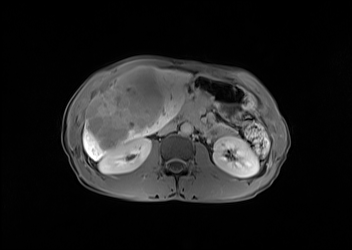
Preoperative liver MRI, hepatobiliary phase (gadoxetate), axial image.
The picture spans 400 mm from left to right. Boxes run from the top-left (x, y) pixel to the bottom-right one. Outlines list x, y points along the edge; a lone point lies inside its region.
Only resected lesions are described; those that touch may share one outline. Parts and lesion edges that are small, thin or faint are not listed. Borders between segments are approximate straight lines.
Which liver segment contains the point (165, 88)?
Segment IV.
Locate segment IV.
Outline 139,67 180,70 193,74 183,88 183,104 173,118 165,125 131,70.
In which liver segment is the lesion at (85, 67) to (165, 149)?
Segments IV, V and VI.
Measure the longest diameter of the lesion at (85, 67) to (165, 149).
About 106 mm.
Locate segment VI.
Outline 97,93 156,132 133,138 105,153 98,160 93,160 83,145 83,132 86,108.
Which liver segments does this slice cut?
Segments IV, V and VI.